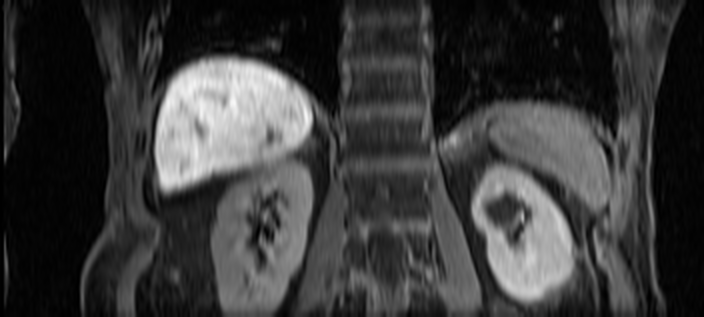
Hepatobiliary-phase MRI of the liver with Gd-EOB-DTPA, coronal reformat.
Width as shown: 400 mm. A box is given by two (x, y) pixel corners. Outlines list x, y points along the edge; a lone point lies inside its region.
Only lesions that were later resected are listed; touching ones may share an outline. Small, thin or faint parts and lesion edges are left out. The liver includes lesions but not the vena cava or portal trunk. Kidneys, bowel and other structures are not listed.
The liver occupies (156, 58)-(311, 189). The spleen is seen at (490, 106)-(605, 205).
No lesion that was later resected is cut by this slice.